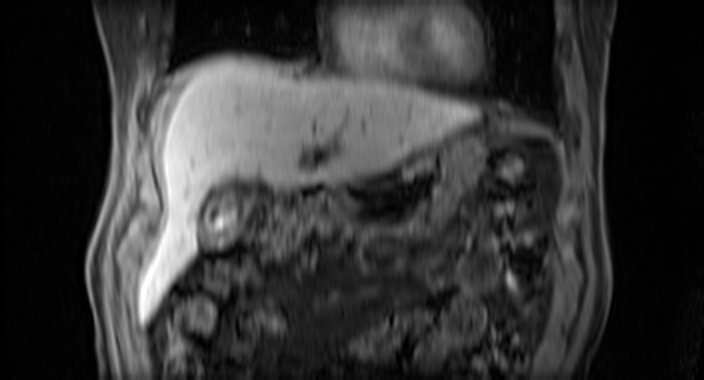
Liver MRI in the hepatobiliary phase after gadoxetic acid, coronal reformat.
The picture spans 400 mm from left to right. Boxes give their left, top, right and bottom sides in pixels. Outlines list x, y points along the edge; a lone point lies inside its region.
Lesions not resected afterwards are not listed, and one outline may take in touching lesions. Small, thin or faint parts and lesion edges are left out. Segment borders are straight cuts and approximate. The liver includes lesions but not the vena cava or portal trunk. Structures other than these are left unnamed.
The liver lies at outline (215, 58) (272, 63) (291, 79) (412, 84) (431, 95) (466, 100) (477, 114) (466, 126) (425, 141) (390, 168) (365, 178) (307, 178) (304, 184) (267, 184) (264, 178) (240, 178) (238, 173) (219, 178) (205, 191) (195, 217) (197, 251) (173, 275) (153, 310) (141, 316) (140, 286) (168, 220) (164, 143) (170, 117) (192, 69).
No resected lesion lies on this slice.